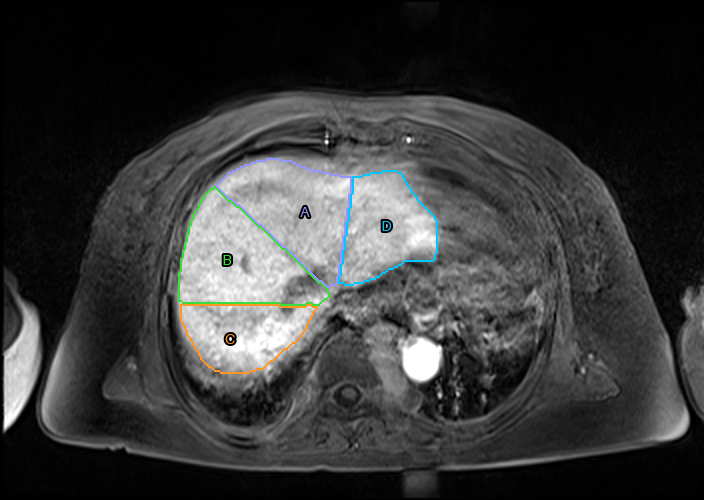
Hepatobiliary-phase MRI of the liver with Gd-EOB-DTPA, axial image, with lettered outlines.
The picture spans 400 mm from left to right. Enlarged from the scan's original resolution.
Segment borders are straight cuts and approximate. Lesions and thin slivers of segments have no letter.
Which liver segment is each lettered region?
A: segment 4
B: segment 8
C: segment 7
D: segment 2